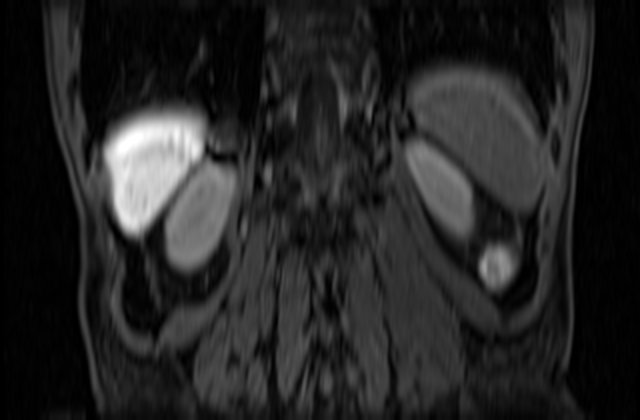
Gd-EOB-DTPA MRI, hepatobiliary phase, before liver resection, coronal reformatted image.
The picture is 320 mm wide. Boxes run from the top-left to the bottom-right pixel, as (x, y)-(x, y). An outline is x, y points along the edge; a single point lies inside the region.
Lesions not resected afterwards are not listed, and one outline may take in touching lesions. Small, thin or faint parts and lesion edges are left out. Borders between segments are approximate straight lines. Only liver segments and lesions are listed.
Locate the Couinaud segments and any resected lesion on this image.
Segment VI (right posterior section, inferior): (144, 172). Segment VII (right posterior section, superior) lies at (151, 125).
No lesion that was later resected is cut by this slice.